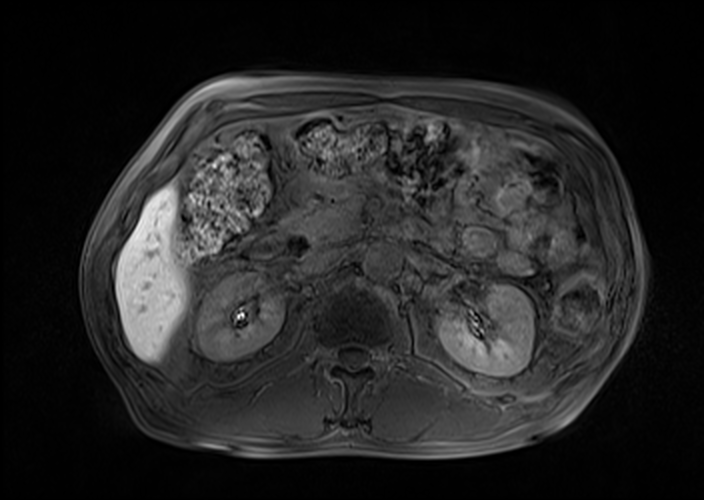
Preoperative liver MRI, hepatobiliary phase (gadoxetate), axial image.
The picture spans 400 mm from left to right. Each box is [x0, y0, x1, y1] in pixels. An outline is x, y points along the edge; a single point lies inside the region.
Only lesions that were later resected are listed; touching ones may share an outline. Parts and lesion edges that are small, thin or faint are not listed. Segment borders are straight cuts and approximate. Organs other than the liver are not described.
Located structures:
- Segment 5: outline 166,186 175,188 175,221 169,232 169,255 179,269 118,269 118,256 134,233 144,206
- Segment 6: outline 116,270 181,270 185,276 185,313 155,361 144,361 132,351 116,299
No resected lesion lies on this slice.